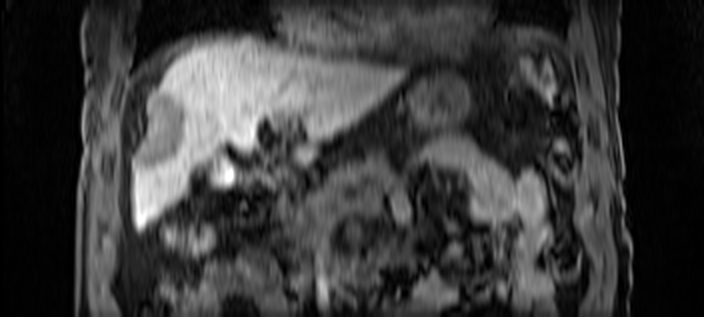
Preoperative liver MRI, hepatobiliary phase (gadoxetate), coronal reconstruction from the axial series.
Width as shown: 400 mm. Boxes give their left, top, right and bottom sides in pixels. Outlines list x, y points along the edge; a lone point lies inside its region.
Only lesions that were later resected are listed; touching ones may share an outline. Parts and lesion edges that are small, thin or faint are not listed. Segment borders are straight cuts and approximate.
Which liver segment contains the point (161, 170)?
S5.
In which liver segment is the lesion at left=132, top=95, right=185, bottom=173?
S8 with extension into S5.
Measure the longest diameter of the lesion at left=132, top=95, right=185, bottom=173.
About 50 mm.
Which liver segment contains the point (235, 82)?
S4.
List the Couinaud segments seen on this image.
S2, S3, S4, S5 and S8.
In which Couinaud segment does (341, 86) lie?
S2.
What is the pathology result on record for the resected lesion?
Hepatocellular carcinoma.